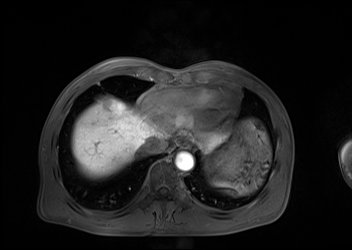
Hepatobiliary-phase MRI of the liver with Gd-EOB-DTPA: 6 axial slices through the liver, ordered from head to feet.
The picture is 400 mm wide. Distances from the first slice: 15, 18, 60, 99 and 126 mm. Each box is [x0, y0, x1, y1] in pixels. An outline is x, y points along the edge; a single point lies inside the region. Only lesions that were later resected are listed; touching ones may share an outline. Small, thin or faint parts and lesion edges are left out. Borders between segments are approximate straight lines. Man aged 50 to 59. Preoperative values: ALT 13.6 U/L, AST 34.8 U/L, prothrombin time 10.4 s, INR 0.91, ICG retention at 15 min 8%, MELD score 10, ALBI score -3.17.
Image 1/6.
Cuts Couinaud segments II, IV, VII and VIII. Lesion at [103, 99, 111, 110], in Couinaud segments IV and VIII, 15 mm across on this slice, darker than the surrounding parenchyma.
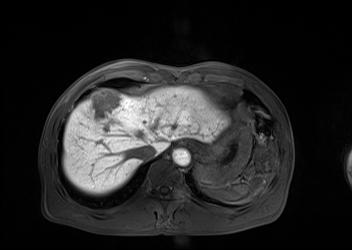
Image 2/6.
Cuts Couinaud segments I, II, IV, VII and VIII. Lesion at [90, 90, 121, 121], located in Couinaud segments IV and VIII, longest diameter 40 mm here, hypointense to the surrounding liver.
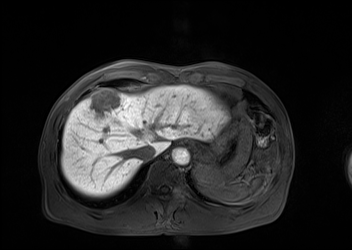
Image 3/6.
Cuts Couinaud segments I, II, IV, VII and VIII. Lesion at [89, 90, 120, 118], in Couinaud segments IV and VIII, measuring 38 mm on this slice, hypointense to the surrounding liver.
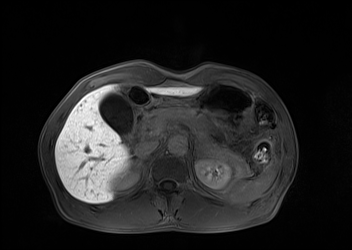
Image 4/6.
Cuts Couinaud segments III, IV, V and VI.
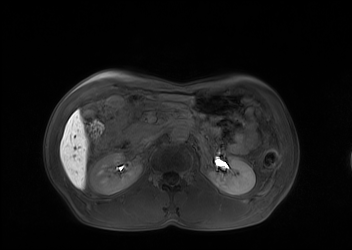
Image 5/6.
Cuts the liver.
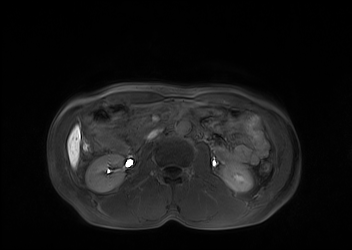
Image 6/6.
Cuts the liver.
Summary: lesion in Couinaud segments IV and VIII, up to 41 mm across; later resected. Pathology after resection: hepatocellular carcinoma. Non-tumoral liver on pathology: fibrosis or cirrhosis.
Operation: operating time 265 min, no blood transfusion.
Outcome: no grade B/C post-hepatectomy liver failure.